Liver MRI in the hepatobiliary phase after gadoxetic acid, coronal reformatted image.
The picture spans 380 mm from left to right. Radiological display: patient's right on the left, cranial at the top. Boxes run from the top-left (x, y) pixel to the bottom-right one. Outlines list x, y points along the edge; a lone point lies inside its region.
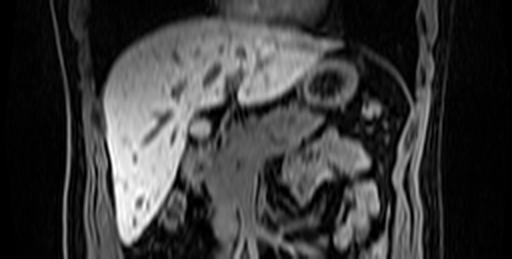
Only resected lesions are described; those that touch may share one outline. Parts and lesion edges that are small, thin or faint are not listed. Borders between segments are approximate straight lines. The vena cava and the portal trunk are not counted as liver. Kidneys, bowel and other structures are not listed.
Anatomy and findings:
- Liver: outline 195,16 228,24 286,28 314,40 334,40 335,47 318,56 288,88 268,100 244,104 240,99 244,74 231,76 223,86 222,100 191,114 185,144 163,201 141,233 125,242 118,229 106,136 106,82 112,65 137,40 165,24
No lesion that was later resected is cut by this slice.